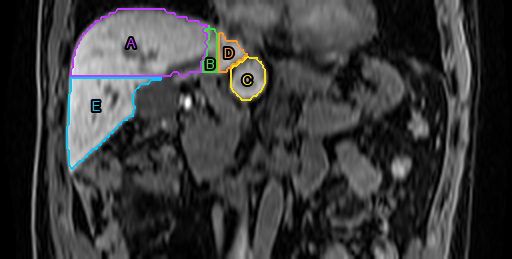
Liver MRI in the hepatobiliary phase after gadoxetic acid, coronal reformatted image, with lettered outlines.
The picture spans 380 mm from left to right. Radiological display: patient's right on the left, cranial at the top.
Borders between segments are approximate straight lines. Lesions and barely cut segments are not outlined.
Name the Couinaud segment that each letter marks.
A: segment VIII
B: segment IV
C: segment I
D: segment II
E: segment V